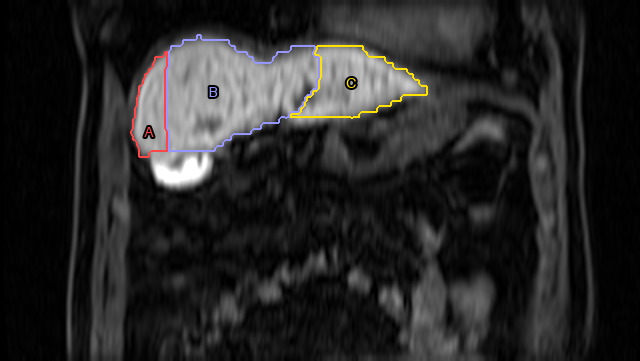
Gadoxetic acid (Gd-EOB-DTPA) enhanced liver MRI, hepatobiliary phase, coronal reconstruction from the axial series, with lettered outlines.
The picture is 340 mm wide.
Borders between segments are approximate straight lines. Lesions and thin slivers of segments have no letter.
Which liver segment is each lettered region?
A: Couinaud segment VIII
B: Couinaud segment IV
C: Couinaud segment II